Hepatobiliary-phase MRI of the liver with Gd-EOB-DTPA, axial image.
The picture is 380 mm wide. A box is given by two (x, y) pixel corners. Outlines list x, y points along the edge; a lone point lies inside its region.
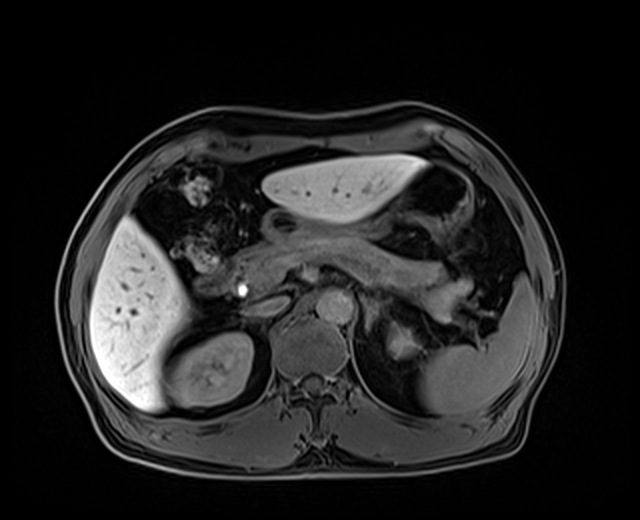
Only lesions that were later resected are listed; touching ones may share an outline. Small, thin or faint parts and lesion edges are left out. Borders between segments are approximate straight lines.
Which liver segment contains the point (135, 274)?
Couinaud segment V.
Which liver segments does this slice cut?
Couinaud segments III, V and VI.
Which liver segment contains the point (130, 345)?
Couinaud segment VI.
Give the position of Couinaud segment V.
Outline (130, 214) (145, 224) (153, 241) (161, 246) (177, 270) (191, 300) (189, 313) (90, 305) (110, 236) (120, 218).